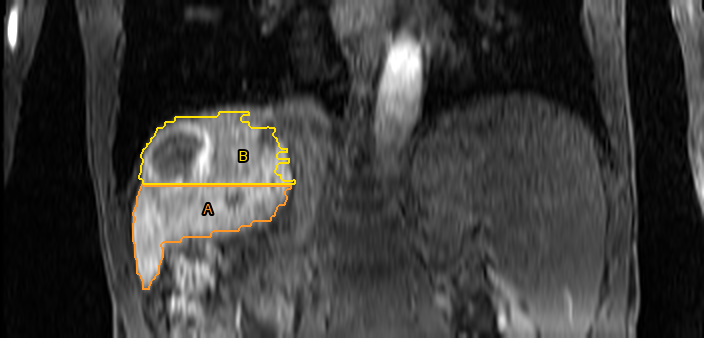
Gd-EOB-DTPA MRI, hepatobiliary phase, before liver resection, coronal reformatted image, with regions outlined and lettered.
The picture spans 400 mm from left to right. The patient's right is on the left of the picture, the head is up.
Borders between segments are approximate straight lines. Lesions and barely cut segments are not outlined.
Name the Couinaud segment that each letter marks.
A: Couinaud segment V
B: Couinaud segment VIII